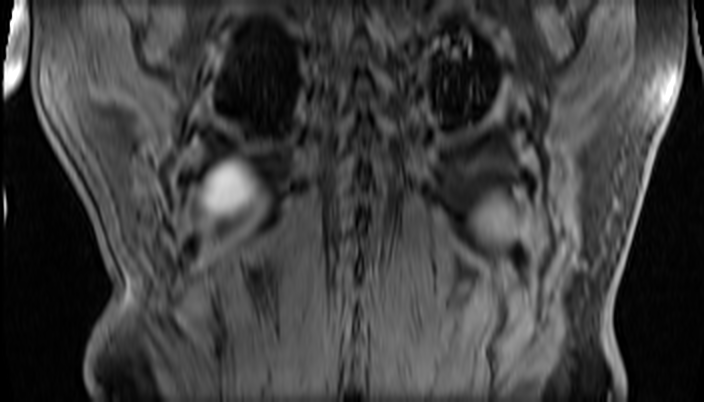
Gadoxetic acid (Gd-EOB-DTPA) enhanced liver MRI, hepatobiliary phase, coronal reformat.
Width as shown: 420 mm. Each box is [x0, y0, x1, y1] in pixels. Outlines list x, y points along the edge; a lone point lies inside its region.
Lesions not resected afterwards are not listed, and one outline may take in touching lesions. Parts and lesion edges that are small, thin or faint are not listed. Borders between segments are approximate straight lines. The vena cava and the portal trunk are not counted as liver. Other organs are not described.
The liver is seen at outline 217,166 246,166 247,181 265,182 264,185 253,187 253,194 257,199 247,200 244,205 237,205 234,210 213,210 212,202 205,200 202,192 206,177 212,176.
This slice passes through no resected lesion.